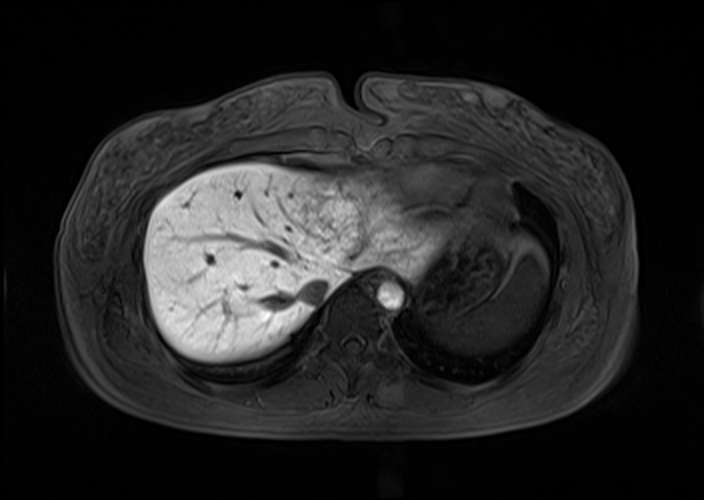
Gadoxetic acid (Gd-EOB-DTPA) enhanced liver MRI, hepatobiliary phase, axial slice.
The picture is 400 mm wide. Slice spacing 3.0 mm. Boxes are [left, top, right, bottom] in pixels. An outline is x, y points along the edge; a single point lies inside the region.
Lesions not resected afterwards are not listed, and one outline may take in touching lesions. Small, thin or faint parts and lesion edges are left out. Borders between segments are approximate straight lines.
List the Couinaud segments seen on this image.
Segments I, II, IV, VII and VIII.
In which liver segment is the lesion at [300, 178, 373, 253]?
Segments II and IV.
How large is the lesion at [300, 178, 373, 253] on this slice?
About 49 mm.
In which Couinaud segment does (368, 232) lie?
Segment II.
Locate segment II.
Outline 332,174 381,190 397,211 413,224 417,233 431,244 427,267 411,279 404,279 393,267 348,269 332,263.
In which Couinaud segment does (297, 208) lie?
Segment IV.
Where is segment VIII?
Outline 194,174 205,176 257,220 315,272 315,279 299,291 152,311 144,273 148,222 162,196.